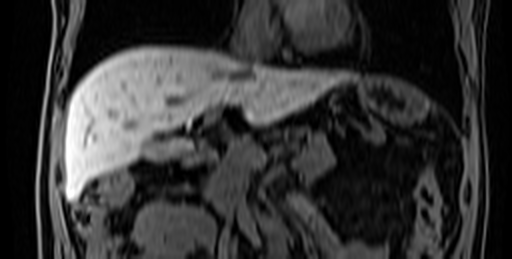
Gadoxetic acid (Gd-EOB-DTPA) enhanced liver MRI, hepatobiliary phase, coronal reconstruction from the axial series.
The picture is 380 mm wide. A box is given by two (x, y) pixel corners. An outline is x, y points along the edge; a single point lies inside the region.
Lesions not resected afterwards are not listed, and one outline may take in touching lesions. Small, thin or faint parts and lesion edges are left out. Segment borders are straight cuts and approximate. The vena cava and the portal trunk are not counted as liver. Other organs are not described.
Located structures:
- Liver: outline (140, 45) (209, 49) (235, 61) (239, 73) (252, 65) (265, 65) (295, 73) (325, 69) (327, 73) (353, 75) (269, 124) (250, 124) (238, 104) (205, 108) (191, 120) (142, 141) (139, 156) (128, 165) (89, 177) (70, 201) (66, 193) (70, 102) (96, 65) (122, 49) (138, 49)
This slice passes through no resected lesion.